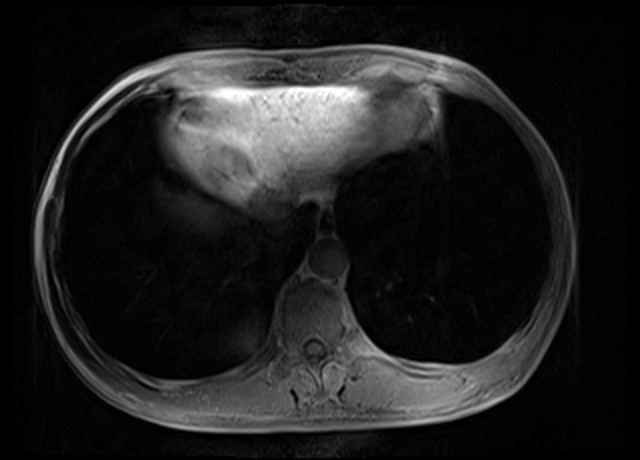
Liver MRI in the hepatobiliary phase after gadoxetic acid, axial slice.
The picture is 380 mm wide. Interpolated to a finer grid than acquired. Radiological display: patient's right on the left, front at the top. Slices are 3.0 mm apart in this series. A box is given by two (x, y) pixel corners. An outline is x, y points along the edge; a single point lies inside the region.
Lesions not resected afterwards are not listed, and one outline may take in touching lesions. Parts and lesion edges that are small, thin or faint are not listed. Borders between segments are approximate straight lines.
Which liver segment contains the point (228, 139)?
Segment 4.
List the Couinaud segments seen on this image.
Segments 2, 4 and 8.